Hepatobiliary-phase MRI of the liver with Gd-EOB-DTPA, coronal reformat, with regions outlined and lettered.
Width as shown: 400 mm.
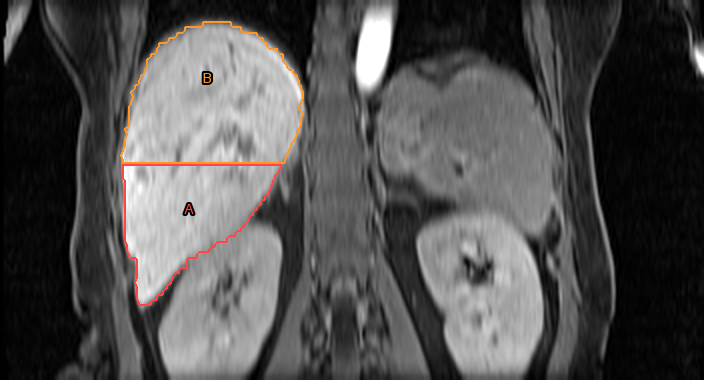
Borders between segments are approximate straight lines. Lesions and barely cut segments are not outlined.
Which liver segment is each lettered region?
A: segment VI
B: segment VII